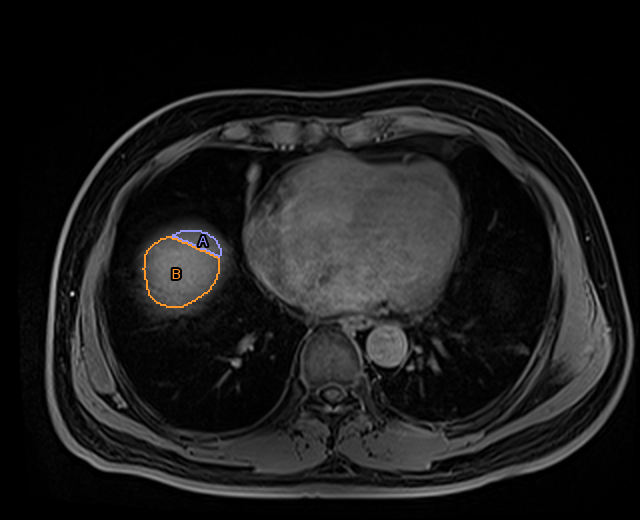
Gd-EOB-DTPA MRI, hepatobiliary phase, before liver resection, axial slice, with lettered outlines.
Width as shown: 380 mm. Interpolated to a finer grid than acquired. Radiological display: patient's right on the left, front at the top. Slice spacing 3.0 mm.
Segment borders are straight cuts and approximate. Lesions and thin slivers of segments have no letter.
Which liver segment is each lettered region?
A: segment 4
B: segment 8